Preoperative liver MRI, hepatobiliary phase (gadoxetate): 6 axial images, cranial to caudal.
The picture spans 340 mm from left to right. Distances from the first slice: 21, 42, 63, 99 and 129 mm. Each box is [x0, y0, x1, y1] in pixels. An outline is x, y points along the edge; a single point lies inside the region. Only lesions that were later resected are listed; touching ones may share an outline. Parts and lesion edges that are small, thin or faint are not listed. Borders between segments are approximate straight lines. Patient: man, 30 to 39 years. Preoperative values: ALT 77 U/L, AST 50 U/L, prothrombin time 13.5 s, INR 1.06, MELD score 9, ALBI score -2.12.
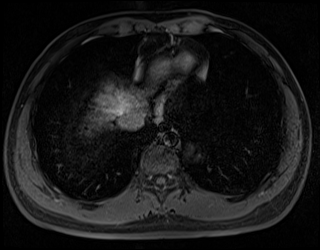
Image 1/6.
Seen here: segments IV, VII and VIII.
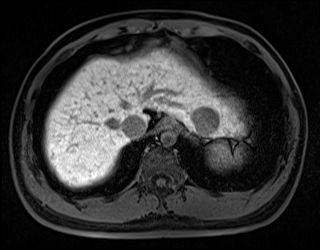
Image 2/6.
Seen here: segments I, II, IV, VII and VIII. Liver lesion at [190, 106, 220, 136], located in segment II, 35 mm across on this slice, darker than the surrounding parenchyma.
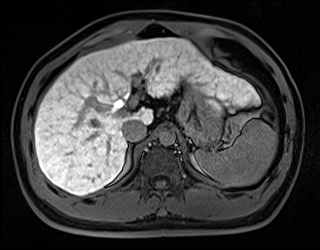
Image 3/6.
Seen here: segments I, III, IV, VII and VIII.
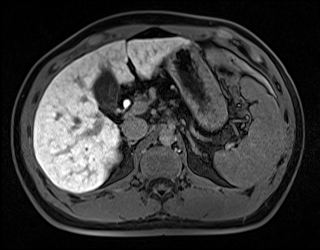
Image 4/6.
Seen here: segments III, IV, V and VI.
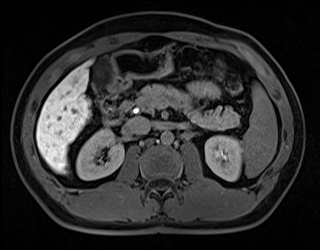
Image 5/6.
Seen here: segments V and VI.
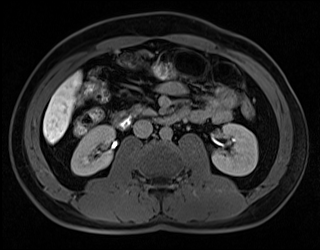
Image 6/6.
Seen here: the liver.
Impression: liver lesion in segment II, up to 38 mm across; later resected. Pathology after resection: hepatocellular carcinoma. Pathology of the surrounding liver: fibrosis or cirrhosis.
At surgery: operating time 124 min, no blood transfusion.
No post-hepatectomy liver failure of grade B or C was recorded.